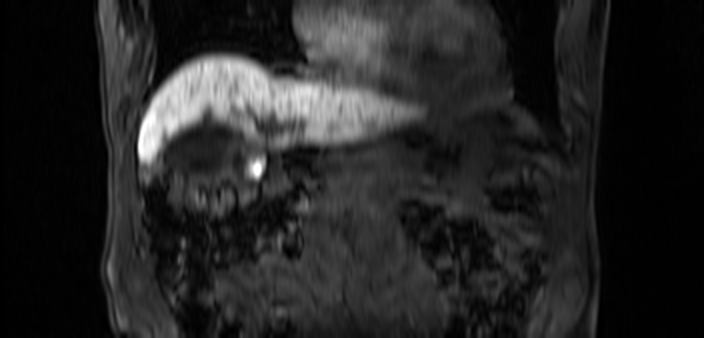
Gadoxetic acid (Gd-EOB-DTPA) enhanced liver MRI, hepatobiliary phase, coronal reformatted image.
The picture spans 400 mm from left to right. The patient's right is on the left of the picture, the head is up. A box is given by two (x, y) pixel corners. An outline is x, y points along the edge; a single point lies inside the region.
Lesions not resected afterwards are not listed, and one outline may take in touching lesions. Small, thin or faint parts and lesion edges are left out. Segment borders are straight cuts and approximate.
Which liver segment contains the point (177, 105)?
Segment 8.
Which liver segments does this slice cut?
Segments 2, 3, 4, 5 and 8.
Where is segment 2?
Outline (303, 79) (308, 79) (311, 85) (351, 85) (353, 90) (376, 90) (379, 95) (394, 95) (397, 100) (414, 100) (421, 107) (423, 120) (415, 120) (412, 126) (295, 126) (290, 117) (300, 104).
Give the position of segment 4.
Outline (211, 53) (238, 53) (241, 58) (264, 63) (275, 79) (300, 79) (299, 104) (289, 120) (259, 120) (255, 130) (263, 138) (262, 142) (245, 142) (236, 126) (201, 126) (200, 58) (208, 58).
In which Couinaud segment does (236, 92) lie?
Segment 4.